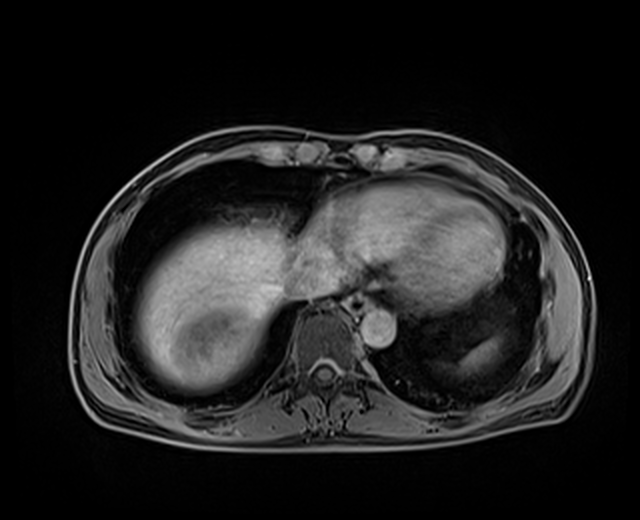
Gadoxetic acid (Gd-EOB-DTPA) enhanced liver MRI, hepatobiliary phase, axial image.
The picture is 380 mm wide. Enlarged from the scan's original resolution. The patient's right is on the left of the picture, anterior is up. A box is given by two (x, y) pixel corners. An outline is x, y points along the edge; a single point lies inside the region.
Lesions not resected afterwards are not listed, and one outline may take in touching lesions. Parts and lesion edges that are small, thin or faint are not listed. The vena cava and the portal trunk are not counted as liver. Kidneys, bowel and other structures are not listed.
The liver lies at (142, 228)-(283, 387). The spleen is seen at outline (488, 340) (497, 342) (497, 345) (499, 346) (497, 353) (487, 363) (476, 367) (473, 371) (470, 371) (469, 373) (462, 371) (462, 368) (460, 367) (462, 358) (467, 356) (470, 352) (477, 350) (484, 342) (487, 342). The lesion lies at (170, 308)-(261, 387), 58 mm across on this slice, darker than the surrounding parenchyma.